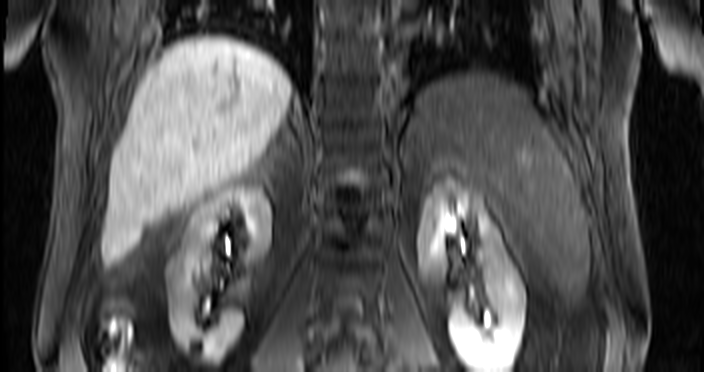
Gd-EOB-DTPA MRI, hepatobiliary phase, before liver resection, coronal reconstruction from the axial series.
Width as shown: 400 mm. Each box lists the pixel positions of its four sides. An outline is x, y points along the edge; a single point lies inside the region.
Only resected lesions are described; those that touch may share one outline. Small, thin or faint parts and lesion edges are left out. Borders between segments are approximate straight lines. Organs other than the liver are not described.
{"segment VI": "outline (129, 110) (286, 110) (287, 114) (260, 162) (241, 168) (232, 179) (211, 179) (193, 193) (192, 202) (165, 208) (158, 220) (147, 220) (133, 254) (105, 266) (100, 228) (110, 196) (108, 170)", "segment VII": "outline (195, 35) (234, 35) (243, 47) (255, 47) (257, 52) (266, 52) (269, 58) (274, 58) (291, 77) (288, 110) (132, 109) (140, 82) (146, 81) (150, 71) (158, 68) (164, 53) (178, 47) (181, 41) (192, 41)"}
No resected lesion lies on this slice.